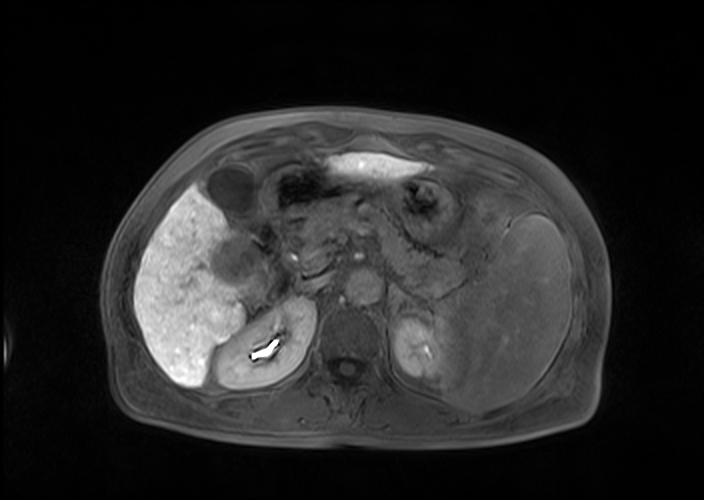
Preoperative liver MRI, hepatobiliary phase (gadoxetate), axial image.
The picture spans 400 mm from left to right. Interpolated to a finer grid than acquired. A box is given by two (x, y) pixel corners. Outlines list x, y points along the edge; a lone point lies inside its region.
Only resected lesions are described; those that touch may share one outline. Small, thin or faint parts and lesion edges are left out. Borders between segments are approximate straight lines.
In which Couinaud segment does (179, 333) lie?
Segment 6.
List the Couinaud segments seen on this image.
Segments 3, 5 and 6.
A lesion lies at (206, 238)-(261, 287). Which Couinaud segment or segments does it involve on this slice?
Segment 5.
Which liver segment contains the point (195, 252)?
Segment 5.